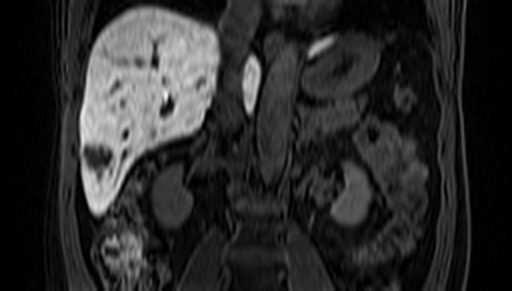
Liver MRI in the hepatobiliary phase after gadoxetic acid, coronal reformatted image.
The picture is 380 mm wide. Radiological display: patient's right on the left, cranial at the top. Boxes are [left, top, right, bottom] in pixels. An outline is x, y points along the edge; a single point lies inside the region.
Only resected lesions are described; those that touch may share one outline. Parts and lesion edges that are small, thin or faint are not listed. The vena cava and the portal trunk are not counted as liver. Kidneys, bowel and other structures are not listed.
The liver occupies [78, 4, 219, 213] and [238, 57, 261, 112] and [310, 37, 331, 52]. The liver lesion is seen at [82, 146, 113, 177], 27 mm across on this slice, hypointense relative to the liver.